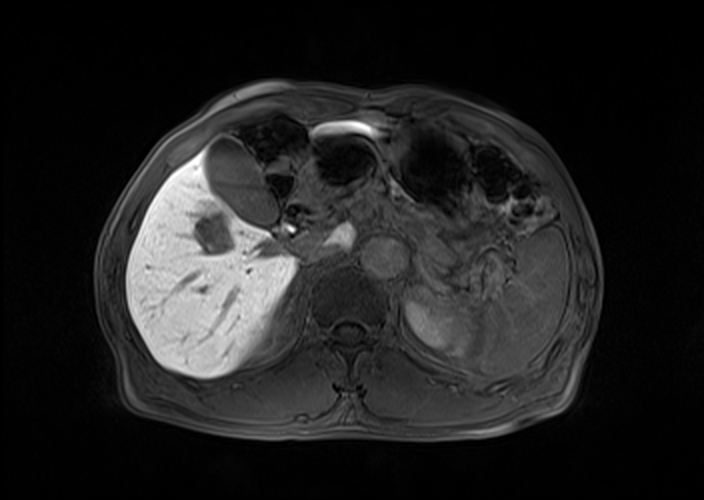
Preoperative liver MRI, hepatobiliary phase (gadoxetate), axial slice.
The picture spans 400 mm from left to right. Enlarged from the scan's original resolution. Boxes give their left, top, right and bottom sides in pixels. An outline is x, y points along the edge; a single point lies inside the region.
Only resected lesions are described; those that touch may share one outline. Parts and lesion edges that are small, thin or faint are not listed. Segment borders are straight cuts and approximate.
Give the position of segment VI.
Outline (264, 250) (279, 250) (295, 256) (295, 275) (273, 304) (269, 315) (249, 336) (249, 345) (237, 365) (225, 375) (196, 377) (160, 363) (148, 349) (130, 313) (126, 270) (187, 264) (188, 260).
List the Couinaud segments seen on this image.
Segments I, III, V and VI.
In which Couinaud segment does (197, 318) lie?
Segment VI.
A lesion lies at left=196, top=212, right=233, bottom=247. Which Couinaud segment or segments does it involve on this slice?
Segment V.
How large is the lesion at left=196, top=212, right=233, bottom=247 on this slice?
About 25 mm.
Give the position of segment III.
Outline (332, 120) (355, 120) (356, 122) (363, 122) (364, 124) (373, 126) (376, 130) (379, 130) (379, 135) (376, 135) (375, 137) (370, 137) (367, 133) (326, 133) (325, 135) (310, 135) (310, 128) (317, 128) (326, 122) (331, 122).
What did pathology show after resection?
Hepatocellular carcinoma.